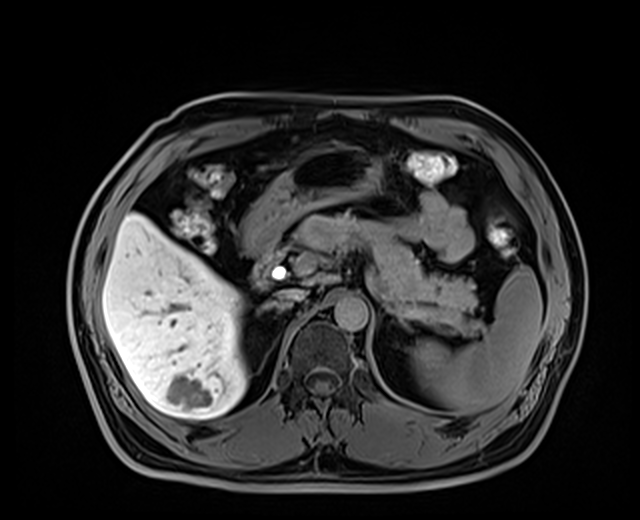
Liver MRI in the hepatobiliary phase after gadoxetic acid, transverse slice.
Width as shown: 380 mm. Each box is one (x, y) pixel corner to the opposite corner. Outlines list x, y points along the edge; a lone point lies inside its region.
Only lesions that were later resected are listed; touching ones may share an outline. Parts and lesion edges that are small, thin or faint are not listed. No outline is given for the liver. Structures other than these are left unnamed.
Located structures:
- Spleen: outline 524,268 529,268 539,296 539,321 527,363 509,389 479,409 456,409 444,403 422,379 420,346 435,344 450,356 457,356 468,346 481,344 494,327 502,290
- Lesion: outline 176,372 185,374 190,380 199,378 201,380 201,387 211,390 213,405 211,407 198,407 197,409 192,409 189,413 184,413 179,405 168,403 166,401 166,388; 30 mm across on this slice